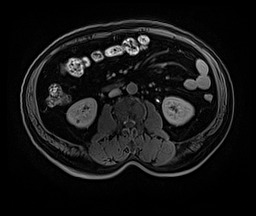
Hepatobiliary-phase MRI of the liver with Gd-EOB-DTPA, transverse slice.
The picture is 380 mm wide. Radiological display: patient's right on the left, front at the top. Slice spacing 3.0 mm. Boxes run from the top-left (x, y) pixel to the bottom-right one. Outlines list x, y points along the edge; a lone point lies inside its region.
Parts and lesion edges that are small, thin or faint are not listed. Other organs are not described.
The right back muscle group (paraspinal) lies at (89, 137) to (128, 165). Left back muscle group (paraspinal): (136, 135) to (174, 163).